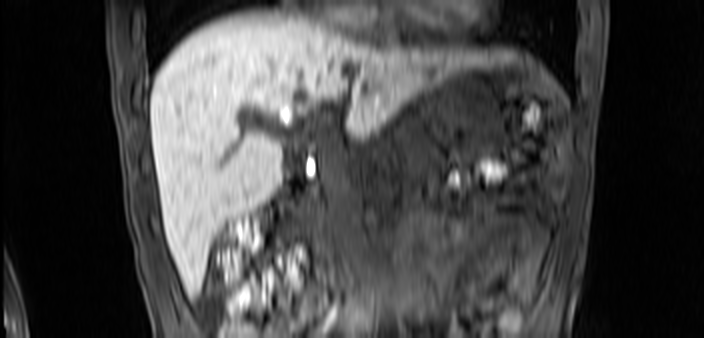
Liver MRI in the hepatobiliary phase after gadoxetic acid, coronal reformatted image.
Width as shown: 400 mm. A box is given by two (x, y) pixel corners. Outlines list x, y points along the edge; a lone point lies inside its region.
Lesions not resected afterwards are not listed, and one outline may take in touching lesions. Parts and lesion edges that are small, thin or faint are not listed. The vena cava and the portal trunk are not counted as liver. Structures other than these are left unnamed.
The liver lies at outline (230, 11) (287, 11) (319, 32) (366, 42) (369, 48) (489, 48) (491, 53) (530, 53) (541, 61) (449, 73) (443, 83) (401, 105) (381, 135) (366, 142) (350, 141) (341, 111) (338, 131) (275, 131) (283, 154) (281, 188) (264, 205) (221, 223) (197, 299) (189, 300) (162, 225) (148, 101) (158, 64) (176, 43) (195, 26). The spleen occupies (544, 164)-(567, 200).
No resected lesion lies on this slice.